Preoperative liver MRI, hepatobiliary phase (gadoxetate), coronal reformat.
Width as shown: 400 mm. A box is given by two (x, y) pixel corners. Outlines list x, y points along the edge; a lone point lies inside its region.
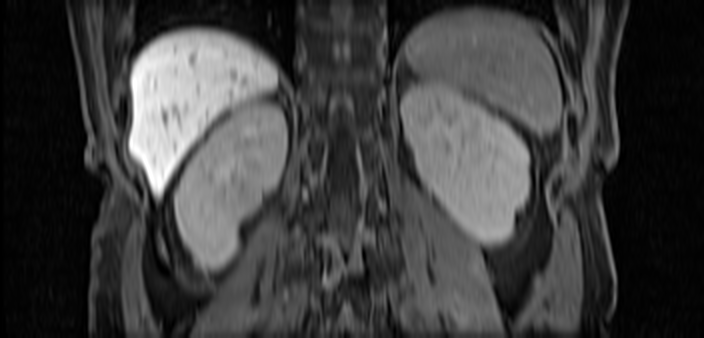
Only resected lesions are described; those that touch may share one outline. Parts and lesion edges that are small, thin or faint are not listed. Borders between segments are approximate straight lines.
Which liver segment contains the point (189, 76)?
Couinaud segment VII.
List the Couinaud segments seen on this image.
Couinaud segments VI and VII.
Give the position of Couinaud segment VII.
Outline (171, 32) (228, 32) (238, 37) (273, 64) (277, 70) (275, 88) (260, 99) (251, 99) (248, 105) (229, 105) (217, 120) (134, 120) (130, 75) (138, 54) (149, 42).
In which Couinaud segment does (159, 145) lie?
Couinaud segment VI.